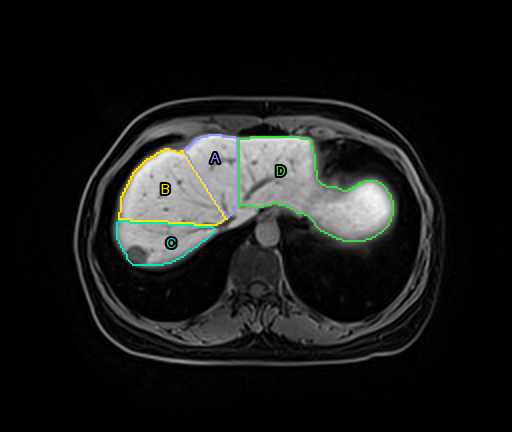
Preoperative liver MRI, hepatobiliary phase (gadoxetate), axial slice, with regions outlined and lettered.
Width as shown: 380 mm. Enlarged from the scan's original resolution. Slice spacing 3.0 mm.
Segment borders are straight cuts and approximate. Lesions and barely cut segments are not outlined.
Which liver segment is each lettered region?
A: S4
B: S8
C: S7
D: S2